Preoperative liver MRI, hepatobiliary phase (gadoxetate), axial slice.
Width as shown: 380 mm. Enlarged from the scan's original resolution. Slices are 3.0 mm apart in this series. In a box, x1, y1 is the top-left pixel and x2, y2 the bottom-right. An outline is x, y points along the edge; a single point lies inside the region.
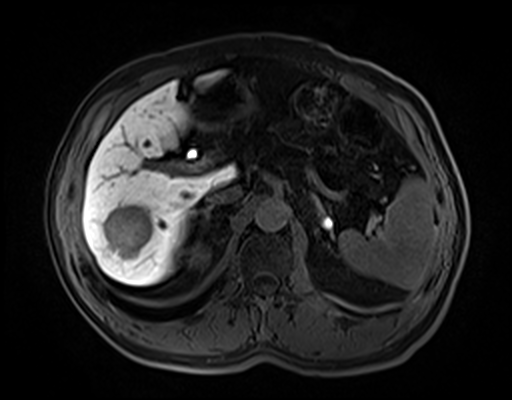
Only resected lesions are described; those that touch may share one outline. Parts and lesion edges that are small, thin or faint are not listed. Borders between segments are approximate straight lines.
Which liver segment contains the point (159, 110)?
S4.
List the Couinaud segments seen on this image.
S1, S4, S5 and S6.
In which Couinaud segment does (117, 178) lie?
S5.
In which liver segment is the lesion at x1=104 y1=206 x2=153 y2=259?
S6.
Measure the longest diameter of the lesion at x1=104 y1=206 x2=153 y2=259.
About 42 mm.
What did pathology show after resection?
Hepatocellular carcinoma.